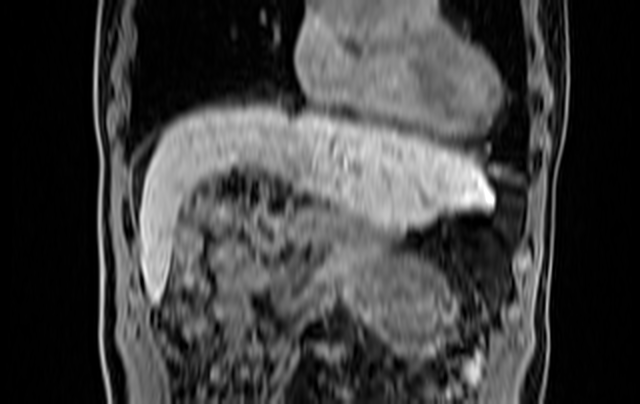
Gd-EOB-DTPA MRI, hepatobiliary phase, before liver resection, coronal reconstruction from the axial series.
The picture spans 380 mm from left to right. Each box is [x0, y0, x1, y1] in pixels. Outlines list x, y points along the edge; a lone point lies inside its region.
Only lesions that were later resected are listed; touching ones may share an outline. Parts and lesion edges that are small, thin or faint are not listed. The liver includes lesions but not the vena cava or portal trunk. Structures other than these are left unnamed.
{"liver": "outline 249,106 276,106 293,121 305,111 316,111 333,121 426,131 424,141 465,152 483,167 495,193 493,210 441,211 430,226 365,226 356,211 295,191 278,171 225,171 197,181 181,198 165,286 153,302 146,296 140,261 140,203 152,147 181,116 246,111"}
This slice passes through no resected lesion.